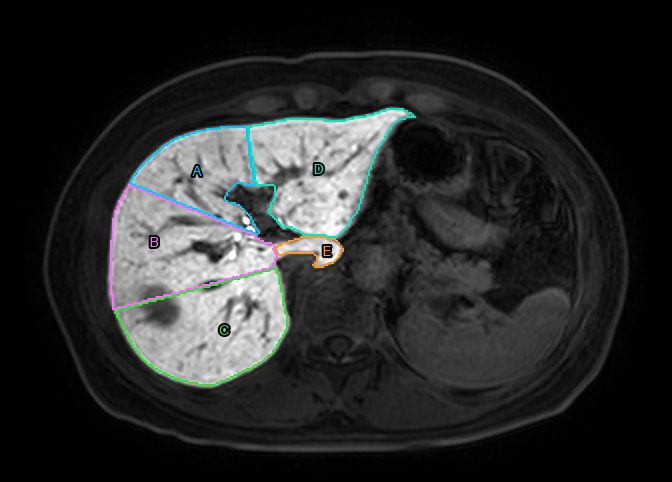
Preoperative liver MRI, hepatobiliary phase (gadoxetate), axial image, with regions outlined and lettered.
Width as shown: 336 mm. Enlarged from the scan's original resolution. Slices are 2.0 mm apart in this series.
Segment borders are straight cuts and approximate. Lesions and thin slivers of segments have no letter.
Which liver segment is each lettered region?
A: segment IV
B: segment VIII
C: segment VII
D: segment III
E: segment I